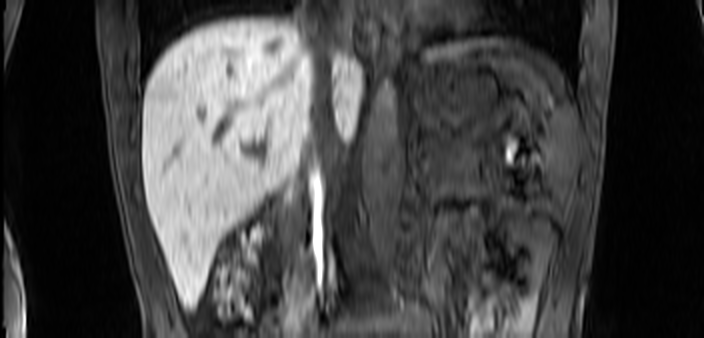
Preoperative liver MRI, hepatobiliary phase (gadoxetate), coronal reconstruction from the axial series.
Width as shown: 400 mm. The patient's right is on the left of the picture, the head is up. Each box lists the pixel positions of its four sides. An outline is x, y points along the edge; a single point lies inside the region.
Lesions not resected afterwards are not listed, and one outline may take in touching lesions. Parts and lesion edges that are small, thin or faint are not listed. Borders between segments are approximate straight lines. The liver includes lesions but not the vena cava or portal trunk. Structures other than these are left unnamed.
The liver lies at left=142, top=16, right=317, bottom=316 and left=330, top=48, right=367, bottom=147. The spleen occupies left=542, top=111, right=577, bottom=194.